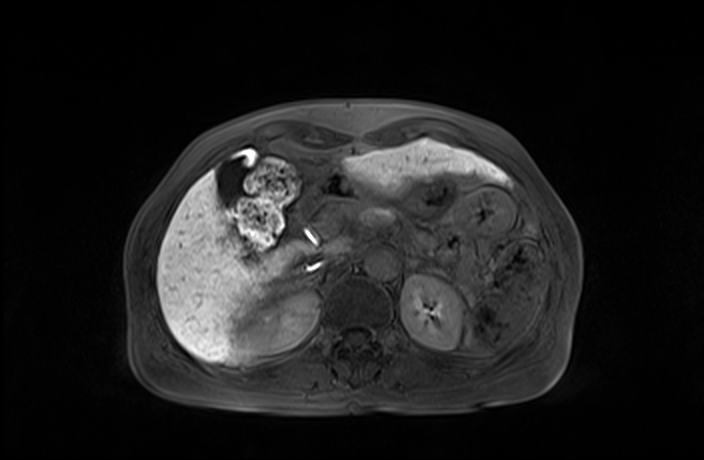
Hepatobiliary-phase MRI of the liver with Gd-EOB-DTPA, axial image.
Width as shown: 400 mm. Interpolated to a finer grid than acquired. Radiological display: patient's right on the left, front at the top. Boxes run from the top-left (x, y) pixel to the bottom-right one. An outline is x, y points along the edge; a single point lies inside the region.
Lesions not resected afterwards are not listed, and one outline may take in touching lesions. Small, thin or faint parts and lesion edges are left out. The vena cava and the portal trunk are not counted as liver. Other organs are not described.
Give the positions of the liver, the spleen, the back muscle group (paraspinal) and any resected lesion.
Liver: outline 212,170 215,170 217,180 219,225 229,247 237,252 237,261 242,266 263,270 261,279 233,316 233,353 227,361 206,361 178,343 168,327 158,297 158,252 180,200 204,172 and outline 422,138 431,138 452,148 465,148 495,164 511,178 511,187 475,173 432,173 412,177 397,193 392,193 356,179 342,169 342,162 348,156 397,148. The spleen occupies outline 514,244 531,244 541,258 541,297 533,300 529,321 513,339 498,341 478,337 476,304 480,290 496,258 504,248. The right back muscle group (paraspinal) is seen at (293, 375). The left back muscle group (paraspinal) lies at (413, 370).
No lesion that was later resected is cut by this slice.